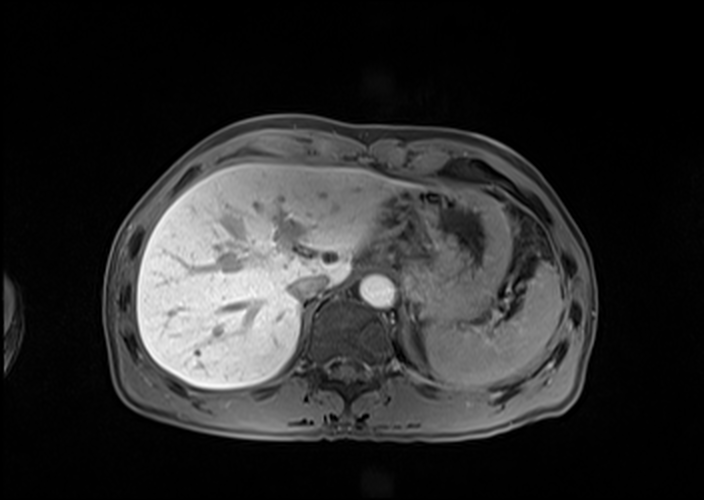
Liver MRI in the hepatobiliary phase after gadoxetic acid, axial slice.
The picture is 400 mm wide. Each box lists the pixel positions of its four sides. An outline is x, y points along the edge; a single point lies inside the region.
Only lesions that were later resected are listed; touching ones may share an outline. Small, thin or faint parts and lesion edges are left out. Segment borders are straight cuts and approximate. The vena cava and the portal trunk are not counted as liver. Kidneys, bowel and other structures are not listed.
{"liver": "outline (234, 164) (355, 168) (393, 180) (401, 189) (379, 208) (363, 245) (351, 250) (351, 269) (341, 283) (332, 285) (327, 275) (297, 278) (291, 295) (299, 300) (299, 335) (295, 349) (285, 363) (273, 375) (247, 387) (204, 389) (166, 369) (146, 349) (138, 329) (138, 272) (150, 236) (168, 208) (198, 180)", "spleen": "outline (544, 266) (551, 266) (557, 274) (557, 323) (547, 343) (523, 367) (503, 379) (470, 383) (450, 379) (428, 363) (426, 332) (466, 336) (493, 332) (518, 315) (528, 284)"}
No resected lesion lies on this slice.